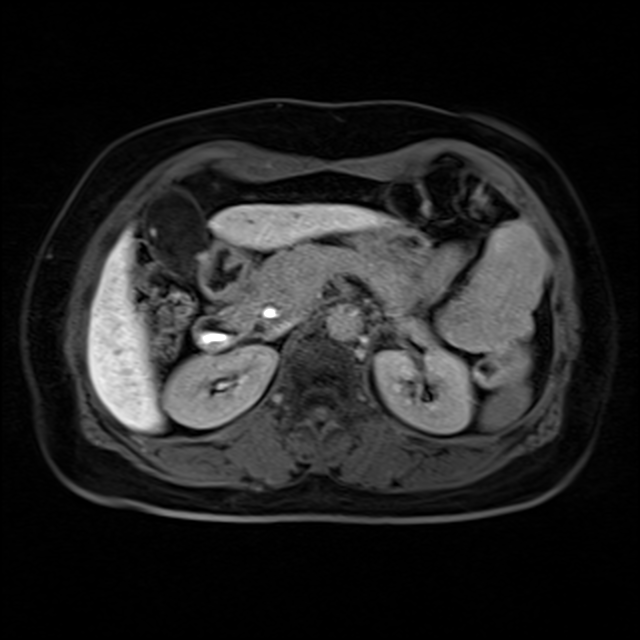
Gd-EOB-DTPA MRI, hepatobiliary phase, before liver resection, axial slice.
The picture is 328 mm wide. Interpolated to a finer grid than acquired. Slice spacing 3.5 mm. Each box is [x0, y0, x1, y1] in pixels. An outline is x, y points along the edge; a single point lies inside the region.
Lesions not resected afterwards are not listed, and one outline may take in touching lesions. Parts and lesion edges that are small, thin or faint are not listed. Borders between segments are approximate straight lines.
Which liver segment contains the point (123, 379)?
Segment VI (right posterior section, inferior).
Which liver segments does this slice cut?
Segments III, V and VI.